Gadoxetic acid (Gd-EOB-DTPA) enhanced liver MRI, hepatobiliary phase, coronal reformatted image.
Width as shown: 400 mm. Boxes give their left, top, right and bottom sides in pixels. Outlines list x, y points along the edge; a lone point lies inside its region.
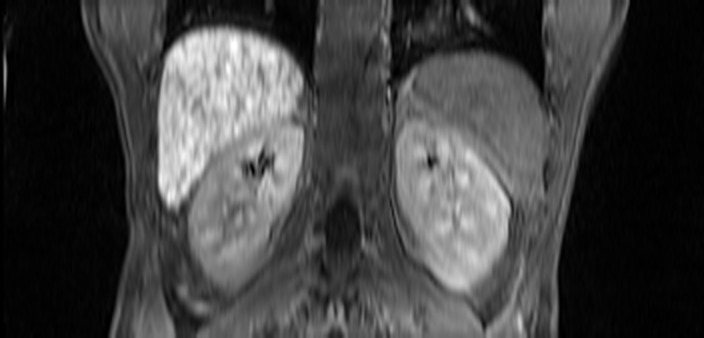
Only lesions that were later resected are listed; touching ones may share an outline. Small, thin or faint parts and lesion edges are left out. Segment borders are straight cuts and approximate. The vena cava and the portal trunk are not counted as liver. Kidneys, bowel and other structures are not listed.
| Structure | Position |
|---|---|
| liver | left=158, top=26, right=301, bottom=210 |
| spleen | left=416, top=58, right=539, bottom=179 |
No lesion that was later resected is cut by this slice.